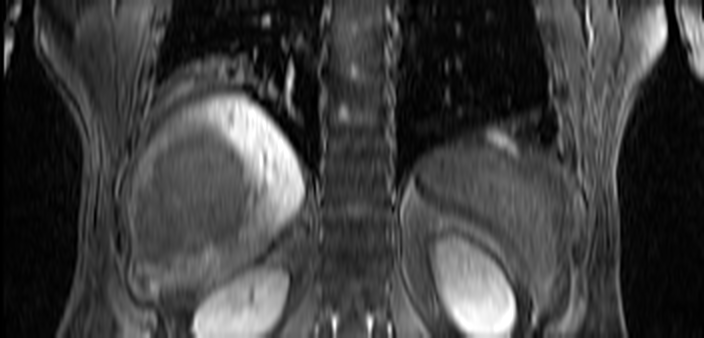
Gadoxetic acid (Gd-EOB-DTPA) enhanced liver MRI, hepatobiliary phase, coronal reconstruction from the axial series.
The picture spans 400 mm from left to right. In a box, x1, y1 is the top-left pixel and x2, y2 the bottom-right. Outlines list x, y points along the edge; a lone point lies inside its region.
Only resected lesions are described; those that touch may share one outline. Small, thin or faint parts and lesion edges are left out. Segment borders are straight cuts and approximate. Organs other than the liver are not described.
S2 occupies x1=484 y1=132 x2=519 y2=152. S5 occupies x1=124 y1=180 x2=189 y2=289. S6 occupies x1=188 y1=179 x2=303 y2=279. S7 lies at x1=188 y1=95 x2=299 y2=179. S8: x1=142 y1=106 x2=189 y2=179. Hepatic lesion: x1=130 y1=127 x2=253 y2=289, located in S5, S6, S7 and S8, 101 mm across on this slice, darker than the surrounding parenchyma.